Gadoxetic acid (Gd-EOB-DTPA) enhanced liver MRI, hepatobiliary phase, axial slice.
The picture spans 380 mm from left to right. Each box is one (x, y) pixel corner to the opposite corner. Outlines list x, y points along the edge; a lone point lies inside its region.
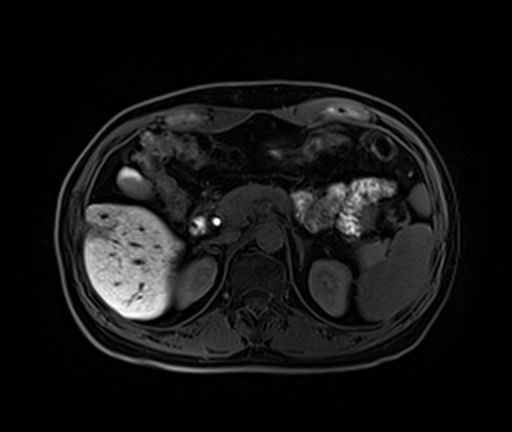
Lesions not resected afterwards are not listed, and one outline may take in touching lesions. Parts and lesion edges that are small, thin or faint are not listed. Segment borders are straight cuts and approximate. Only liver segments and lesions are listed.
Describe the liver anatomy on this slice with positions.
Segment V lies at (84, 204) to (177, 265). Segment VI occupies (86, 258) to (171, 317). The lesion lies at (92, 226) to (111, 237), lying in segment V, measuring 15 mm on this slice, hypointense to the surrounding liver.